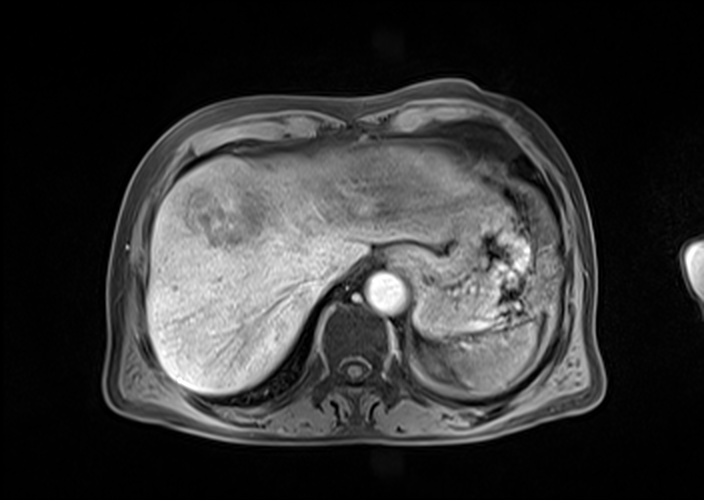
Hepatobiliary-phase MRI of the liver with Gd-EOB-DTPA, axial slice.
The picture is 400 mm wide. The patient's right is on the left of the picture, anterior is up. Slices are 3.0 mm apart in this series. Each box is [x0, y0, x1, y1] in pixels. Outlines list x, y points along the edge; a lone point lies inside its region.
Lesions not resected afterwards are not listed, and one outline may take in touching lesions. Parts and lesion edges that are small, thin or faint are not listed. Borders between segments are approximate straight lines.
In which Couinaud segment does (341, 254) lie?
Segment 1.
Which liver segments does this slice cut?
Segments 1, 2, 4, 7 and 8.
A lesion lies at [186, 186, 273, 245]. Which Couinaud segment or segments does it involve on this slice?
Segment 8 with extension into segment 4.
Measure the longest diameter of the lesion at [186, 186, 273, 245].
About 51 mm.
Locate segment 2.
Outline 386,148 407,148 441,156 469,182 469,189 453,200 449,208 449,231 439,241 390,239 366,243 359,239 334,237 318,160 328,154 361,154.
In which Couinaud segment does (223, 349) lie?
Segment 7.
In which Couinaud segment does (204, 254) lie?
Segment 8.